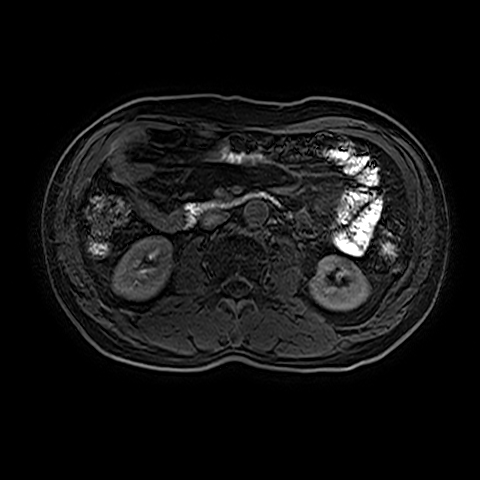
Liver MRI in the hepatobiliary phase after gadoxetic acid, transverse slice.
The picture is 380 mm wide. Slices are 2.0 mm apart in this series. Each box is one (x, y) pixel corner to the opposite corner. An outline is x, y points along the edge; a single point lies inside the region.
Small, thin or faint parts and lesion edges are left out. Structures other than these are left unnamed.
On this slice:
- Right back muscle group (paraspinal): (136, 301) to (232, 353)
- Left back muscle group (paraspinal): (242, 309) to (338, 358)